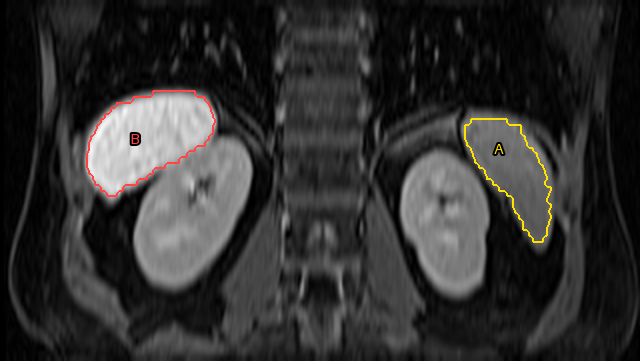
Gadoxetic acid (Gd-EOB-DTPA) enhanced liver MRI, hepatobiliary phase, coronal reformat, with regions outlined and lettered.
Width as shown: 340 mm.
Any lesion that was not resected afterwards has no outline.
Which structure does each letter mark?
A: spleen
B: liver